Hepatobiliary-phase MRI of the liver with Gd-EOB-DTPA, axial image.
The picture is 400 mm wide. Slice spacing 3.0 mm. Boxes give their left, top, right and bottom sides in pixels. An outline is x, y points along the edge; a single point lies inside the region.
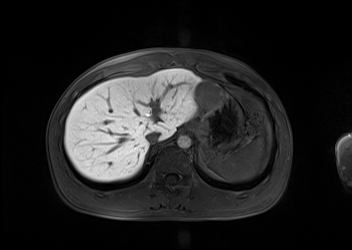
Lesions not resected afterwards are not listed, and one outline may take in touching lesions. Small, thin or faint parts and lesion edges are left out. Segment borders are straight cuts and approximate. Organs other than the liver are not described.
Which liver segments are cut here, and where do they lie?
Segment I lies at (167, 130). Segment II lies at (183, 93). Segment IV lies at (142, 93). Segment VII lies at (104, 161). Segment VIII: (101, 113). The lesion occupies left=195, top=80, right=222, bottom=109, in segment II, 35 mm across on this slice, hypointense relative to the liver.